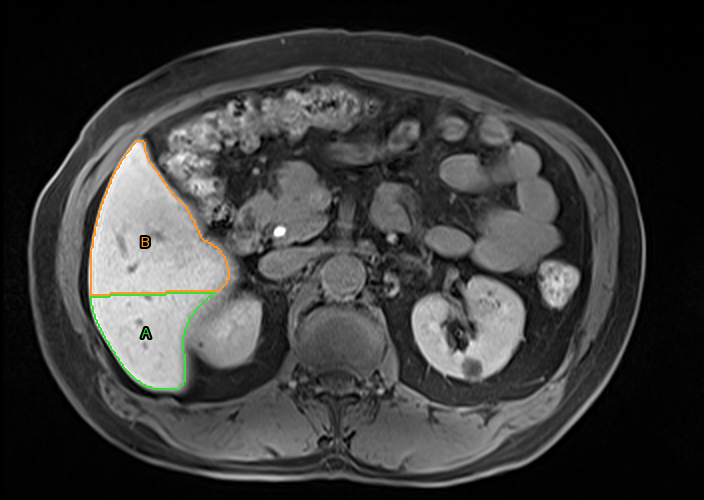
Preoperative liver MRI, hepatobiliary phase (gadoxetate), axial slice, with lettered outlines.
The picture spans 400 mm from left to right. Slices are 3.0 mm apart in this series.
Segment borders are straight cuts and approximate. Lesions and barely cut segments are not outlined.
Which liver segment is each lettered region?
A: segment VI (right posterior section, inferior)
B: segment V (right anterior section, inferior)